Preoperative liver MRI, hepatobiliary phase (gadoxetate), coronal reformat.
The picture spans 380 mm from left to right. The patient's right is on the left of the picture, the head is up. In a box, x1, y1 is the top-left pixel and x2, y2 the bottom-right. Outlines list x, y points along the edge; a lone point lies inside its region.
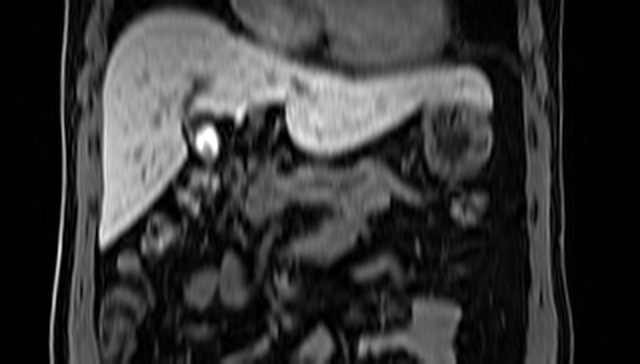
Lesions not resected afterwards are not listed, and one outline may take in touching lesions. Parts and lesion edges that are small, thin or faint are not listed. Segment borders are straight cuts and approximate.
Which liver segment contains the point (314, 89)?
Segment 2.
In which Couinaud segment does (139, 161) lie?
Segment 5.
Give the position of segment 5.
x1=98 y1=126 x2=187 y2=247.
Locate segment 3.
x1=284 y1=111 x2=411 y2=156.
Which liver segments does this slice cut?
Segments 2, 3, 4, 5 and 8.